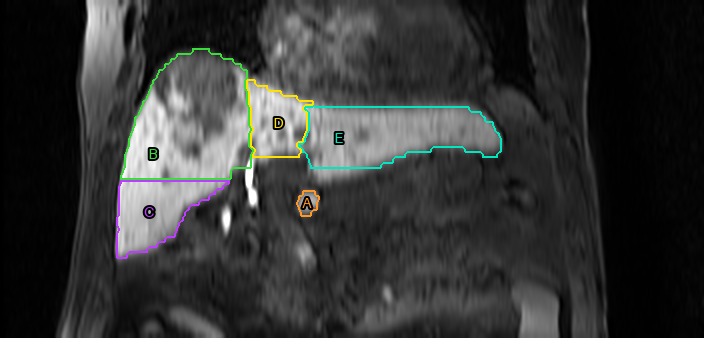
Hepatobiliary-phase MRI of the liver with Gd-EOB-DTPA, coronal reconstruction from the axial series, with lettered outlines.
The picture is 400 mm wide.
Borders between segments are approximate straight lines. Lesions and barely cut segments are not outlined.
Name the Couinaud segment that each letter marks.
A: segment 1
B: segment 8
C: segment 5
D: segment 4
E: segment 2